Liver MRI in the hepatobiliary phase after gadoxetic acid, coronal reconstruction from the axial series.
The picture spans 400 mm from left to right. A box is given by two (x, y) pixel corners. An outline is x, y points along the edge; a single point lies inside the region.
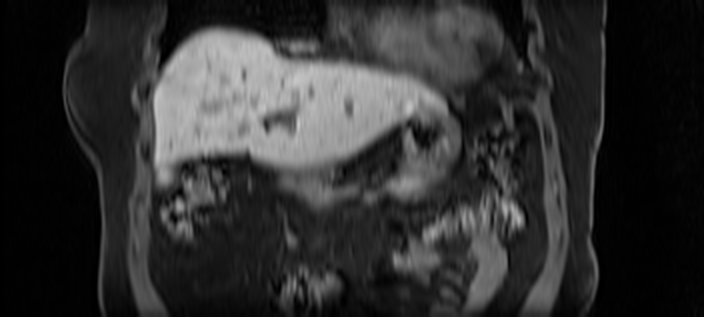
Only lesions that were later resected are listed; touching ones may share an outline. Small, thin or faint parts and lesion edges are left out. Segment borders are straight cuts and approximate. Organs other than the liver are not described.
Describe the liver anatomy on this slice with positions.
Segment 2 occupies outline (311, 63) (360, 63) (363, 69) (382, 69) (385, 74) (410, 74) (435, 95) (440, 95) (445, 109) (292, 110) (302, 93). Segment 3: outline (292, 111) (411, 114) (394, 121) (349, 157) (337, 157) (334, 163) (287, 168) (284, 163) (263, 163) (254, 157) (274, 127) (292, 120). Segment 4 lies at outline (197, 32) (250, 32) (288, 63) (308, 63) (307, 77) (291, 110) (263, 117) (263, 125) (273, 130) (254, 153) (195, 152) (161, 163) (156, 127) (174, 125) (174, 54). Segment 8: outline (173, 58) (173, 125) (156, 126) (154, 96) (160, 80) (164, 77) (168, 64) (172, 62).